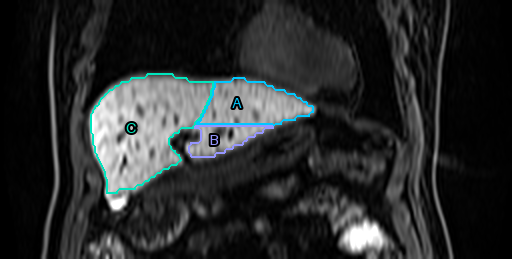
Preoperative liver MRI, hepatobiliary phase (gadoxetate), coronal reformatted image, with lettered outlines.
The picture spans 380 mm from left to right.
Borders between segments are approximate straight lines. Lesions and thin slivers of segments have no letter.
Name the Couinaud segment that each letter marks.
A: segment II
B: segment III
C: segment IV